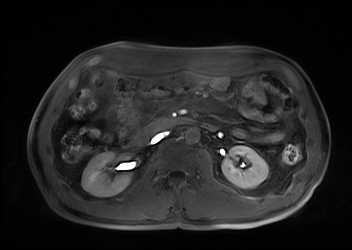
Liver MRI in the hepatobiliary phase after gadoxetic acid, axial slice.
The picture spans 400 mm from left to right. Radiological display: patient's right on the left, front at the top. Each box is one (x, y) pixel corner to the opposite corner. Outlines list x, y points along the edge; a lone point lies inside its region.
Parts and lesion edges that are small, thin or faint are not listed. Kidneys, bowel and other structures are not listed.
Anatomy and findings:
- Right paraspinal musculature: outline 147,187 154,189 157,193 163,191 172,194 173,201 163,217 141,219 121,218 100,214 93,209 94,207 102,205 126,204 135,193
- Left paraspinal musculature: outline 204,187 215,189 230,196 254,201 258,204 258,208 252,212 228,217 190,217 186,214 185,209 180,201 181,194 189,190 198,191